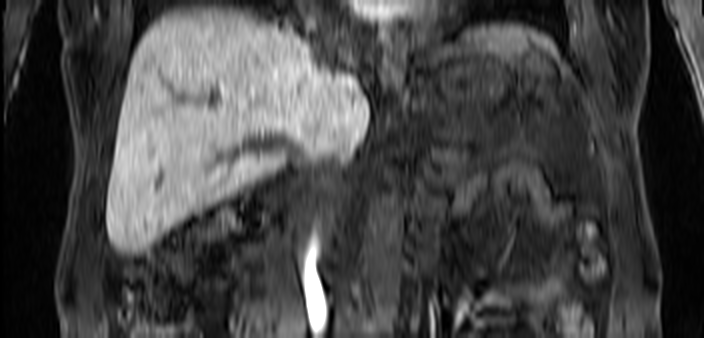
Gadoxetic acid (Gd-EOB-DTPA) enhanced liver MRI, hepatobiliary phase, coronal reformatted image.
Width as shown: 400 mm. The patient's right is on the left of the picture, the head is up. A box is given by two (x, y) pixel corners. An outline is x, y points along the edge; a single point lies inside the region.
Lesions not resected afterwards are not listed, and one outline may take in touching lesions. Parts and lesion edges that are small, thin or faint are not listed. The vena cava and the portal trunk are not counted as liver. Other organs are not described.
Findings:
- Liver: outline (196, 0) (249, 11) (298, 37) (318, 73) (350, 74) (369, 107) (367, 130) (348, 163) (304, 157) (304, 143) (286, 131) (251, 131) (241, 151) (272, 153) (281, 159) (276, 168) (212, 205) (189, 210) (137, 252) (122, 252) (110, 236) (106, 207) (132, 59) (149, 26) (166, 11)